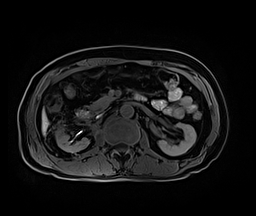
Gadoxetic acid (Gd-EOB-DTPA) enhanced liver MRI, hepatobiliary phase, transverse slice.
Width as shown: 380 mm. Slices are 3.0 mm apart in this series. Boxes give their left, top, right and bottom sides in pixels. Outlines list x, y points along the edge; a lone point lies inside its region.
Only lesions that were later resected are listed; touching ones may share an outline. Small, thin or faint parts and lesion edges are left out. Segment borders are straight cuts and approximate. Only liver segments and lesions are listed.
S6 occupies outline (42, 121) (47, 121) (47, 126) (46, 127) (46, 129) (45, 130) (44, 134) (43, 133) (43, 131) (42, 130).